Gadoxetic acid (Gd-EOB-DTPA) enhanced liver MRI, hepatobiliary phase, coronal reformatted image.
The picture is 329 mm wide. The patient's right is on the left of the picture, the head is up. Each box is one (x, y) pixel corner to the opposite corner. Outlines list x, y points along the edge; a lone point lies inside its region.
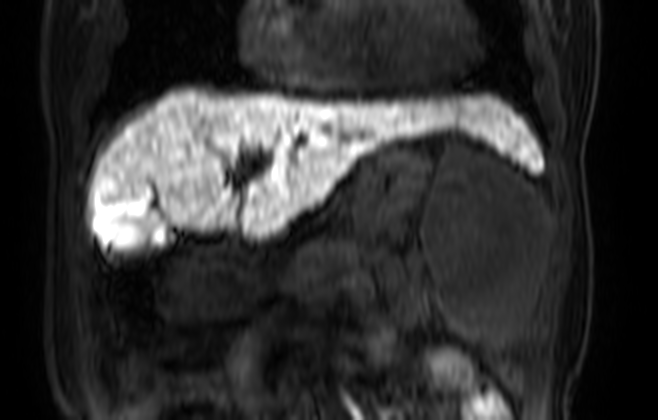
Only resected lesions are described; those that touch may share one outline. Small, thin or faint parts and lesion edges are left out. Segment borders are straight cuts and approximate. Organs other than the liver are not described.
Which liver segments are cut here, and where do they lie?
Couinaud segment II lies at (311, 139). Couinaud segment III: (272, 205). Couinaud segment IV is seen at (210, 127). Couinaud segment VIII is seen at (140, 154).